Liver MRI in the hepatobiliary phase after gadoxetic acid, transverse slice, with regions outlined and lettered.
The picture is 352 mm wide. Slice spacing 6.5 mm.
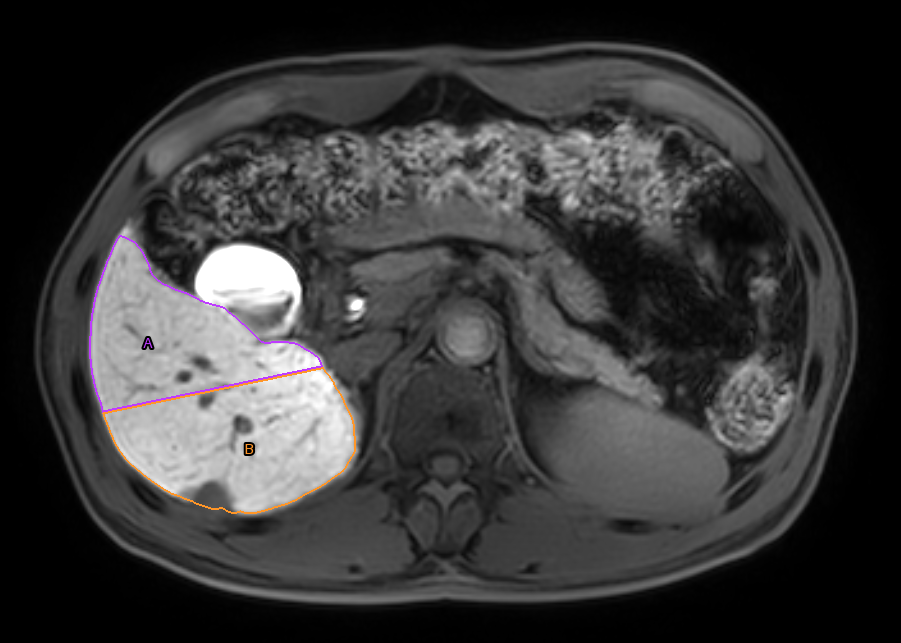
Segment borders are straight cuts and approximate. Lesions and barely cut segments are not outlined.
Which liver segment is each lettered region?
A: segment V (right anterior section, inferior)
B: segment VI (right posterior section, inferior)